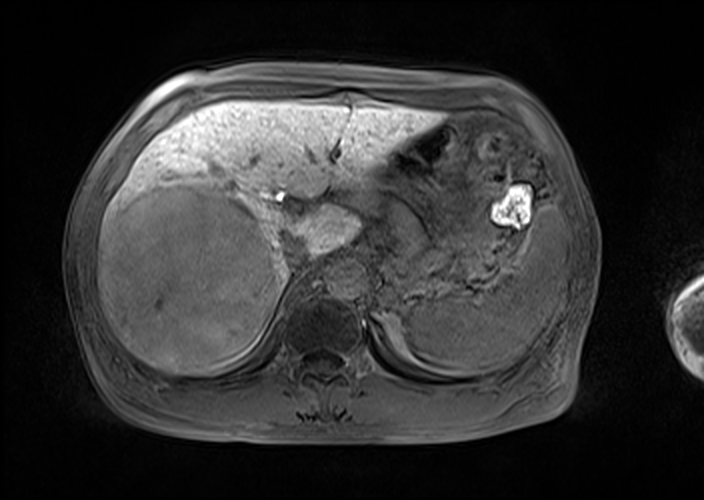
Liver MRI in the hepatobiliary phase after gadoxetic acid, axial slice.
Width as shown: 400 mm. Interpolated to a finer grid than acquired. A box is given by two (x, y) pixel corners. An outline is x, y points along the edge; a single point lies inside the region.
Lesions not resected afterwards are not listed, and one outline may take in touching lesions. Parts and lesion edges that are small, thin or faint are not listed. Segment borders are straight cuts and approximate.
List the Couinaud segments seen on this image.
S1, S3, S4, S7 and S8.
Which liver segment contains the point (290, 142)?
S4.
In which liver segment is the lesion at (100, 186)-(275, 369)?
S7.
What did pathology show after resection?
Hepatocellular carcinoma.